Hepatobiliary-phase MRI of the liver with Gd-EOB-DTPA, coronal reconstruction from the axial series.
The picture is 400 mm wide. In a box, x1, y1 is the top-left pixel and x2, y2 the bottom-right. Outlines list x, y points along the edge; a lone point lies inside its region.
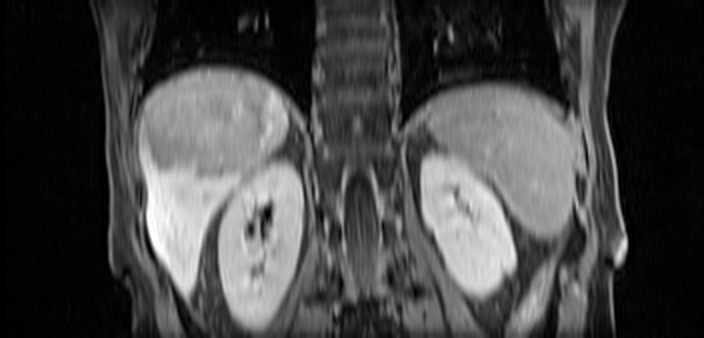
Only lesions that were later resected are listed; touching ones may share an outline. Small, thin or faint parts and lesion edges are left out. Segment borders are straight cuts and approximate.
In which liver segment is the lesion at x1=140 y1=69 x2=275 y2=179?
Segment VII with extension into segment VI.
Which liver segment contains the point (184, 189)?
Segment VI.
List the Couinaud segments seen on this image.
Segments VI and VII.
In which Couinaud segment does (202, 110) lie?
Segment VII.